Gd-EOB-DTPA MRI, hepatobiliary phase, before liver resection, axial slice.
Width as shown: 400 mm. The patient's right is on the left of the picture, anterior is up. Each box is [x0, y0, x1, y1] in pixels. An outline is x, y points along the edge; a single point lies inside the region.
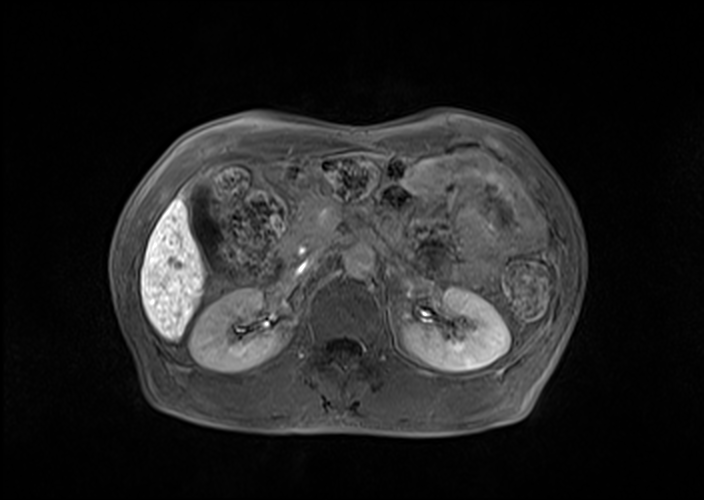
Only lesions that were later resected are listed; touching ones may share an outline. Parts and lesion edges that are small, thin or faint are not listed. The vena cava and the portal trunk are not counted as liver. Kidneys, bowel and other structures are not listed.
The liver is seen at [140, 198, 203, 341]. The right back muscle group (paraspinal) lies at (288, 394). The left back muscle group (paraspinal) is seen at (401, 398).
No lesion that was later resected is cut by this slice.